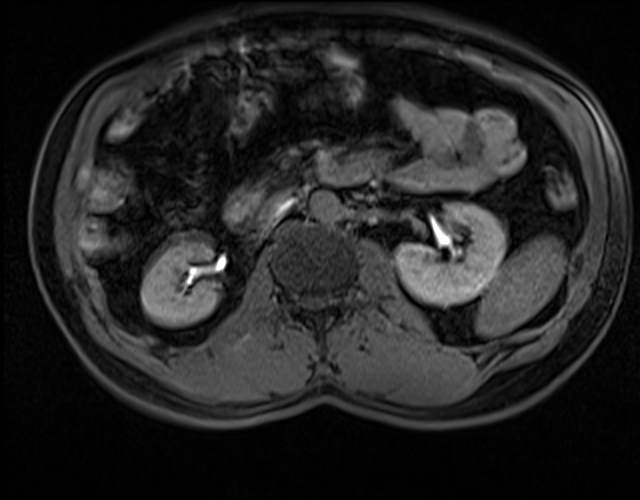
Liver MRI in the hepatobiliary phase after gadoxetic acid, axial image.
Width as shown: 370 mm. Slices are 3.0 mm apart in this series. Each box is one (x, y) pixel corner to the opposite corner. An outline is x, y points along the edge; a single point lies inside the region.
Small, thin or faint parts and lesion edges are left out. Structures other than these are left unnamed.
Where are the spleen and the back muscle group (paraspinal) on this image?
The spleen occupies outline 546,238 555,242 561,254 561,269 549,293 511,329 500,331 499,335 480,331 478,312 488,288 518,254 527,250 530,244 539,244. Right back muscle group (paraspinal): outline 262,326 293,330 307,338 315,359 307,364 311,373 299,391 283,395 270,391 269,401 228,401 188,393 168,377 168,358 198,348 205,348 211,358 214,344. The left back muscle group (paraspinal) is seen at outline 364,316 381,316 417,336 420,342 434,350 463,360 473,372 471,379 455,395 437,401 388,399 381,391 364,391 361,387 350,391 338,377 340,368 328,359 326,338 332,328.